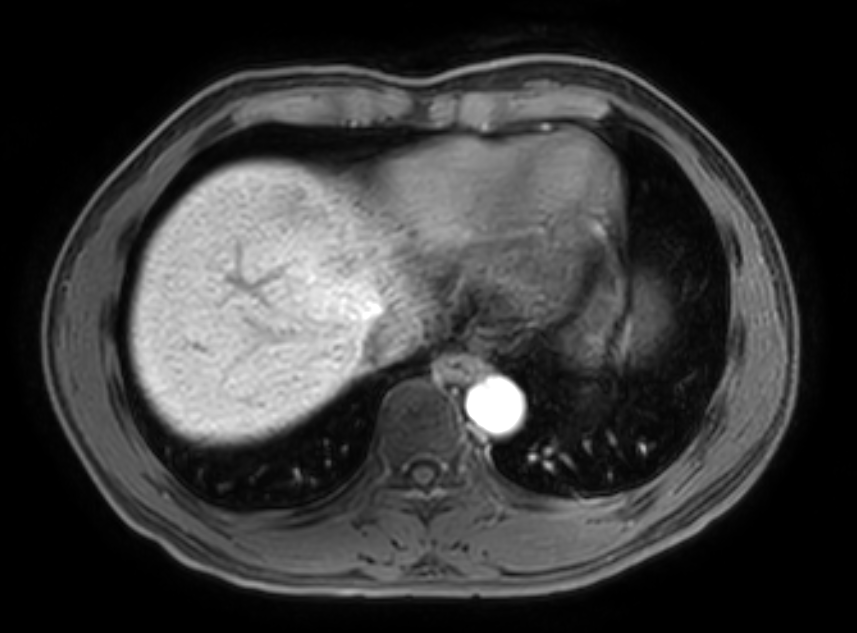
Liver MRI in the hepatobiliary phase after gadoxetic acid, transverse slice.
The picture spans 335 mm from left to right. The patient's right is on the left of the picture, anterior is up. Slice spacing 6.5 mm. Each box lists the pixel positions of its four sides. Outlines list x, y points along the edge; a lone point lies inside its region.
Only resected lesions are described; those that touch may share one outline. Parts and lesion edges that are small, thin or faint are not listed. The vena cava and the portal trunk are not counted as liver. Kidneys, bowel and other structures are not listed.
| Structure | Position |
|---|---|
| liver | outline (264, 162) (304, 167) (352, 193) (385, 275) (386, 300) (373, 314) (359, 371) (332, 398) (263, 437) (230, 443) (196, 440) (167, 426) (138, 391) (128, 355) (138, 281) (152, 242) (184, 198) (226, 170) |
This slice passes through no resected lesion.